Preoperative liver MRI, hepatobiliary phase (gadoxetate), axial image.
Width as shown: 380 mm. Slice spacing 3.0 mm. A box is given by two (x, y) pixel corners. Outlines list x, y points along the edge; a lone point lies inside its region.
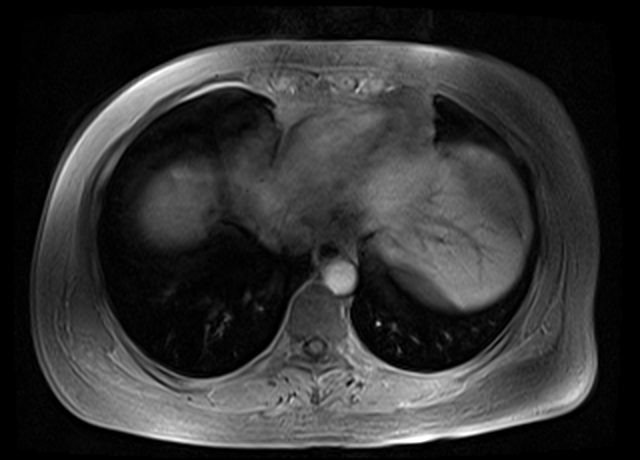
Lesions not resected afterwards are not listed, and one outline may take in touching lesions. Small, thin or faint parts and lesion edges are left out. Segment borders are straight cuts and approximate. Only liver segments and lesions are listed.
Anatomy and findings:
- Segment II (left lateral section, superior): (358, 154)-(463, 257)
- Segment VIII (right anterior section, superior): (140, 168)-(221, 245)
This slice passes through no resected lesion.